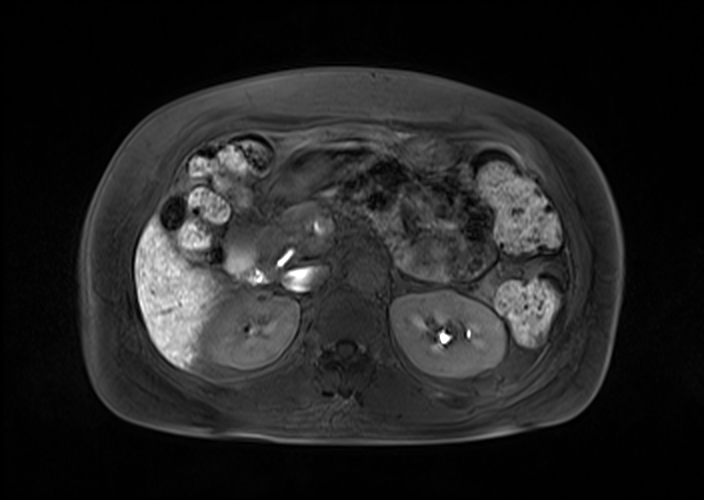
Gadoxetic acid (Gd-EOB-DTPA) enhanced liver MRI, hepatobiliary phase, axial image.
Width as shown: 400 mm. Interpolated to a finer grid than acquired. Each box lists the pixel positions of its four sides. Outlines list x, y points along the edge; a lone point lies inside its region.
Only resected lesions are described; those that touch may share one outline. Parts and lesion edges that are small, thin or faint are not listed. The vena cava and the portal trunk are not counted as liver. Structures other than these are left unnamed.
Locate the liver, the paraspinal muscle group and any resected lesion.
Liver: left=134, top=216, right=215, bottom=369. Right paraspinal muscle group: (296, 388). Left paraspinal muscle group: (390, 394).
This slice passes through no resected lesion.